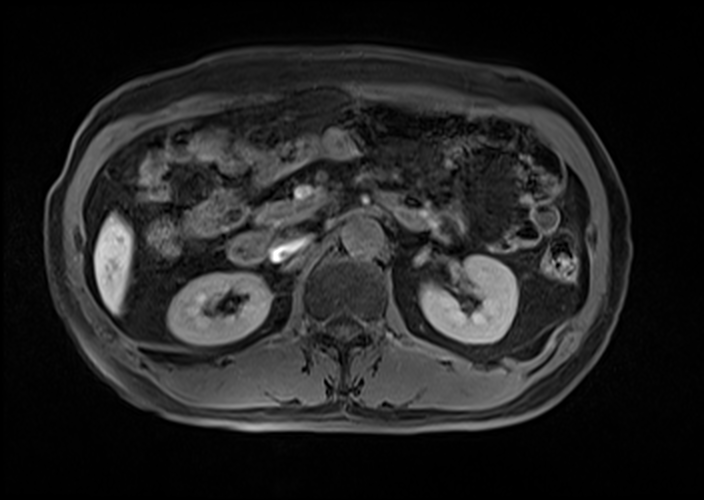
Preoperative liver MRI, hepatobiliary phase (gadoxetate), axial slice.
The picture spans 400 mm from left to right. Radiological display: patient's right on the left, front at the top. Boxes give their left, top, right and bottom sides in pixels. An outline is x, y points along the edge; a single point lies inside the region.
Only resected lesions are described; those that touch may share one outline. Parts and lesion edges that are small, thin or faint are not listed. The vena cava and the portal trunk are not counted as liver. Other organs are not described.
Liver: outline (110, 212) (119, 212) (133, 228) (133, 259) (119, 315) (112, 315) (110, 308) (104, 305) (94, 279) (94, 244). The right back muscle group (paraspinal) is seen at outline (276, 346) (301, 350) (306, 370) (314, 367) (320, 352) (333, 356) (339, 377) (327, 386) (323, 403) (308, 405) (290, 399) (271, 405) (220, 405) (184, 395) (170, 381) (180, 370) (227, 368) (244, 356). The left back muscle group (paraspinal) lies at outline (388, 346) (423, 352) (450, 368) (474, 372) (503, 370) (515, 376) (515, 387) (497, 401) (471, 407) (391, 401) (372, 405) (362, 395) (364, 382) (361, 379) (354, 381) (354, 360) (358, 354) (381, 354).